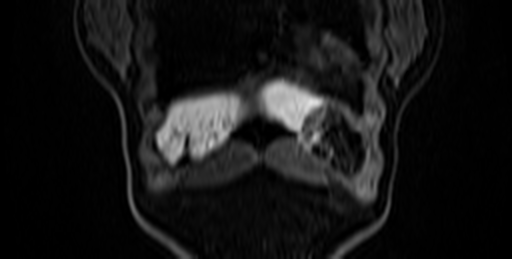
Hepatobiliary-phase MRI of the liver with Gd-EOB-DTPA, coronal reformatted image.
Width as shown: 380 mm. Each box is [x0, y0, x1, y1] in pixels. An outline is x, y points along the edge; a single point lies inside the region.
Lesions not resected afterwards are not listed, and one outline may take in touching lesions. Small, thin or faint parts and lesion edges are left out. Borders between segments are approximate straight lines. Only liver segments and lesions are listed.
Couinaud segment II is seen at outline 202,95 235,95 241,103 247,103 247,109 242,114 188,114 194,99 200,99 and outline 269,82 292,82 294,86 300,86 302,90 308,90 311,95 315,95 317,101 306,114 269,114 266,110 259,110 256,105 256,95. Couinaud segment III: outline 188,115 241,115 241,118 216,147 211,147 203,155 192,155 188,150 190,145 184,130 and outline 270,115 303,115 303,122 298,131 293,131 278,118 270,118. Couinaud segment IV is seen at outline 182,99 193,99 183,128 187,139 183,140 183,150 179,153 179,159 170,163 168,153 158,142 158,132 166,122 172,103 180,103.